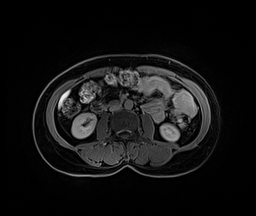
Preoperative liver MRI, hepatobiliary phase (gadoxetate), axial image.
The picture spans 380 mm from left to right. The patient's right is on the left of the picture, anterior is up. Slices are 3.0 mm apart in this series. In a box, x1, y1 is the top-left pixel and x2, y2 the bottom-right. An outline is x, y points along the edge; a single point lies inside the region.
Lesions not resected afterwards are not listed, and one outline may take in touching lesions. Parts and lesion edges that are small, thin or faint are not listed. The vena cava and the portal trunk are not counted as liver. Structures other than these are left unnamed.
{"right paraspinal muscle group": "outline 115,144 123,148 123,156 121,155 121,158 113,164 109,164 103,160 99,160 97,162 100,163 100,165 97,166 90,163 82,154 82,151 87,148 101,148 108,146 112,147", "left paraspinal muscle group": "outline 130,144 137,144 138,146 150,145 152,147 158,146 169,148 171,151 171,154 170,157 160,165 151,165 152,161 150,159 148,159 146,162 142,164 136,163 130,153"}